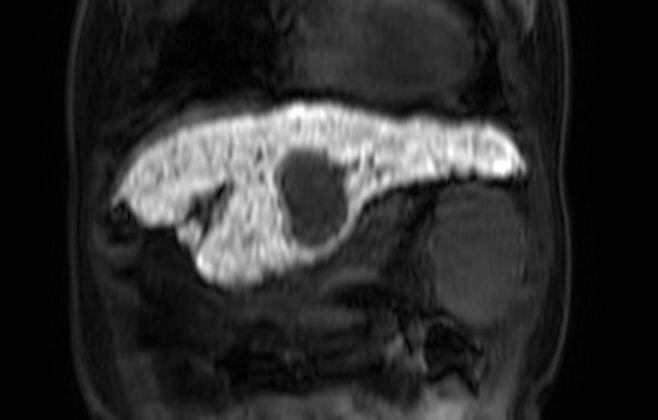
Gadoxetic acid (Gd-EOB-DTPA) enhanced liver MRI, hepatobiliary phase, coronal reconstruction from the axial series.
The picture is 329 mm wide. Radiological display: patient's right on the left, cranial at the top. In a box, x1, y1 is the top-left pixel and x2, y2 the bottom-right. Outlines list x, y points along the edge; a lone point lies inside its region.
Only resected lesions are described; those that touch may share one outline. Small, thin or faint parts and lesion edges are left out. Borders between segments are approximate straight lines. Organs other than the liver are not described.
Couinaud segment II lies at outline 279,100 340,100 355,108 374,108 391,120 449,124 486,120 491,128 515,137 527,170 510,179 480,175 228,179 244,162 244,149 260,130 264,113 276,108. Couinaud segment III occupies outline 227,180 409,182 369,199 351,225 351,238 322,263 261,275 264,283 236,291 215,291 198,278 194,248 210,234 216,205 232,190. Couinaud segment IV occupies outline 199,108 267,110 243,162 222,187 195,197 201,238 185,247 170,227 138,222 120,177 131,156 150,150 144,141 153,132 199,116 244,114. The hepatic lesion lies at outline 291,152 322,152 343,173 347,201 343,206 347,214 341,225 343,230 325,237 329,241 326,247 307,251 298,246 292,234 292,213 280,194 280,185 274,182, located in Couinaud segment III with extension into Couinaud segment II, longest diameter 51 mm here, darker than the surrounding parenchyma.